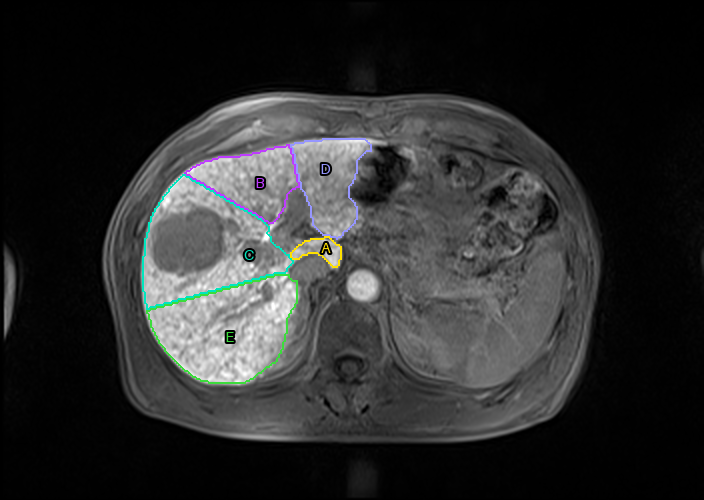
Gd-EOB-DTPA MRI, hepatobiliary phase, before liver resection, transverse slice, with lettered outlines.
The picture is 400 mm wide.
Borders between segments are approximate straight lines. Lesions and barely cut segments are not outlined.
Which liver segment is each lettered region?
A: segment 1
B: segment 4
C: segment 8
D: segment 2
E: segment 7